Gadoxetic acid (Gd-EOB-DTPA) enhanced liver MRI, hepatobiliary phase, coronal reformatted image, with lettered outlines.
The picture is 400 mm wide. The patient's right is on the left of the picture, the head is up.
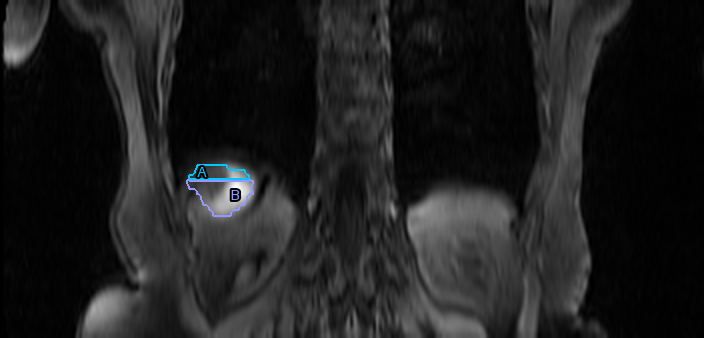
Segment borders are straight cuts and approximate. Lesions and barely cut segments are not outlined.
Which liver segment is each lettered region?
A: S7
B: S6